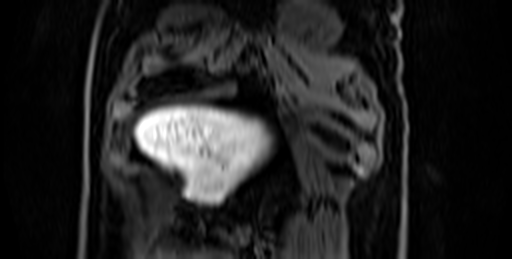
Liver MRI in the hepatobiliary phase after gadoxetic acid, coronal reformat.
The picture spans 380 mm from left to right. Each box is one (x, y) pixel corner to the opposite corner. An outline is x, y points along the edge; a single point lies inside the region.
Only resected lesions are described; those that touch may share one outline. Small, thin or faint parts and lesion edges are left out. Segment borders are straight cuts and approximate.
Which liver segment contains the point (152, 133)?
Segment IV (left medial section).
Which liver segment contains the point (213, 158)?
Segment III (left lateral section, inferior).
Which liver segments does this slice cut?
Segments II, III and IV.